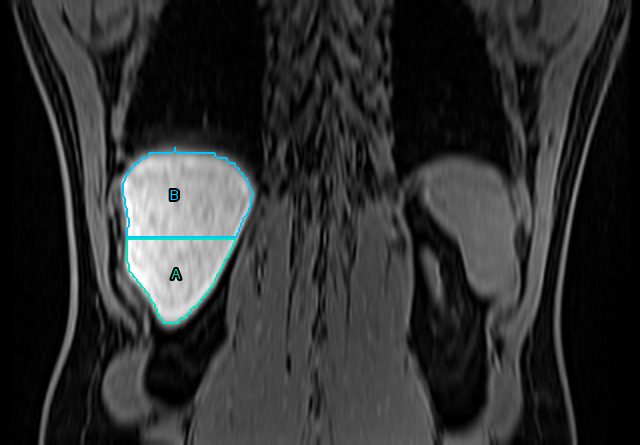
Hepatobiliary-phase MRI of the liver with Gd-EOB-DTPA, coronal reformat, with lettered outlines.
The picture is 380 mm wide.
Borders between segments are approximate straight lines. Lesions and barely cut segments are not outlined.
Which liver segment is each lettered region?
A: segment 6
B: segment 7